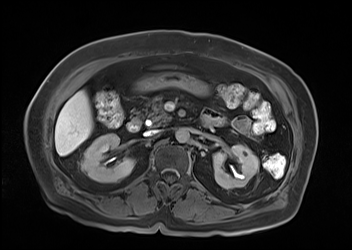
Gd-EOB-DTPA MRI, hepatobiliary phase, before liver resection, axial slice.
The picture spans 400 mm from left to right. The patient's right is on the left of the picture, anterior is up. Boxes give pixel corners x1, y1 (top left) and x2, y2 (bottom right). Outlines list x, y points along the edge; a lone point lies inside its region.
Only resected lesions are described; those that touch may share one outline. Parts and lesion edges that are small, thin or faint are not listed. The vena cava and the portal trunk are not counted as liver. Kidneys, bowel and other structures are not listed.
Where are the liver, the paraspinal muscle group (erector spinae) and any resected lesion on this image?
Liver: x1=55 y1=89 x2=93 y2=155. Right paraspinal muscle group (erector spinae): x1=99 y1=184 x2=161 y2=216. Left paraspinal muscle group (erector spinae): x1=171 y1=189 x2=234 y2=223.